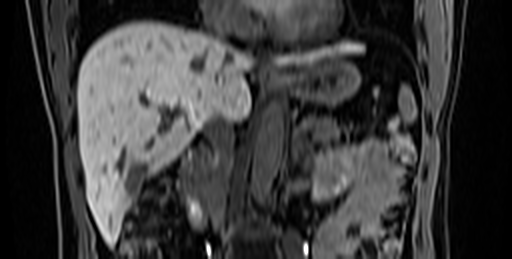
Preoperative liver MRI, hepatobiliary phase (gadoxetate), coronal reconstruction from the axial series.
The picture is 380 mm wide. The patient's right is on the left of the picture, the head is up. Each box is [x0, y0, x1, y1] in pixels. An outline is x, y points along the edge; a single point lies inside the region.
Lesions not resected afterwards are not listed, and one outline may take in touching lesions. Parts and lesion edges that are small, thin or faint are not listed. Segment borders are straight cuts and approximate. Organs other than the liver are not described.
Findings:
- Segment I: outline 227,64 235,65 243,73 249,90 249,112 243,120 202,116 198,108 200,94 206,82
- Segment II: outline 234,57 247,57 247,59 251,61 251,63 249,67 245,69 244,72 241,72 240,69 236,67 235,64 228,63 228,61 232,61 and outline 347,40 351,45 363,45 361,51 334,52 332,56 320,56 318,60 310,60 308,64 278,63 278,57 288,57 290,53 306,53 308,49 332,49 334,45 344,45
- Segment IV: outline 203,36 208,36 210,40 216,40 219,45 223,45 227,63 210,80 207,80 202,88 200,78 202,75
- Segment V: outline 78,105 156,105 161,114 161,130 168,130 179,117 186,116 183,105 196,105 199,110 197,128 181,152 163,165 154,177 149,177 139,193 133,195 112,246 108,245 86,197
- Segment VIII: outline 131,20 158,20 160,24 176,24 184,32 199,33 201,91 198,105 78,104 80,65 88,49 105,32 111,32 119,24 129,24
- Liver lesion: outline 131,162 147,163 147,176 143,179 143,184 139,193 128,193 124,184 126,180 126,171 130,168; in segment V; measuring 27 mm on this slice; hypointense to the surrounding liver